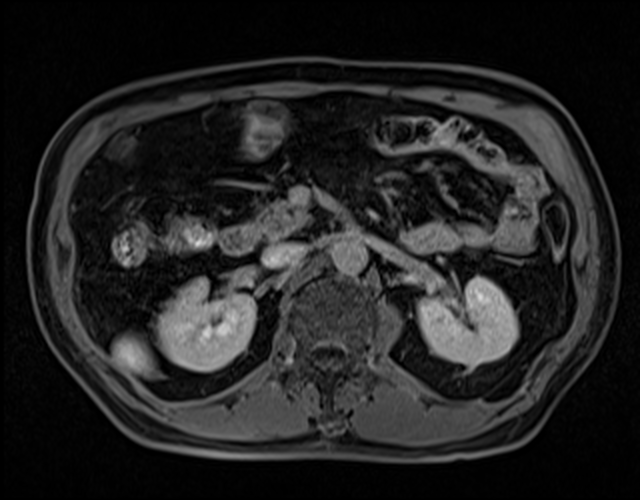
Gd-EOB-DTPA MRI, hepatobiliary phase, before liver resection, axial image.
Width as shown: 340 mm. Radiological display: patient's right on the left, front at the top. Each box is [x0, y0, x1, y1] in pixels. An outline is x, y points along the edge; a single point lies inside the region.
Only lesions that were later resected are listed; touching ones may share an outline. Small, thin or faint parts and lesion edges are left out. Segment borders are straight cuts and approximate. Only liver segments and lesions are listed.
S6: outline 122,332 133,332 141,336 147,344 151,356 151,369 147,373 140,373 122,365 112,353 112,340.